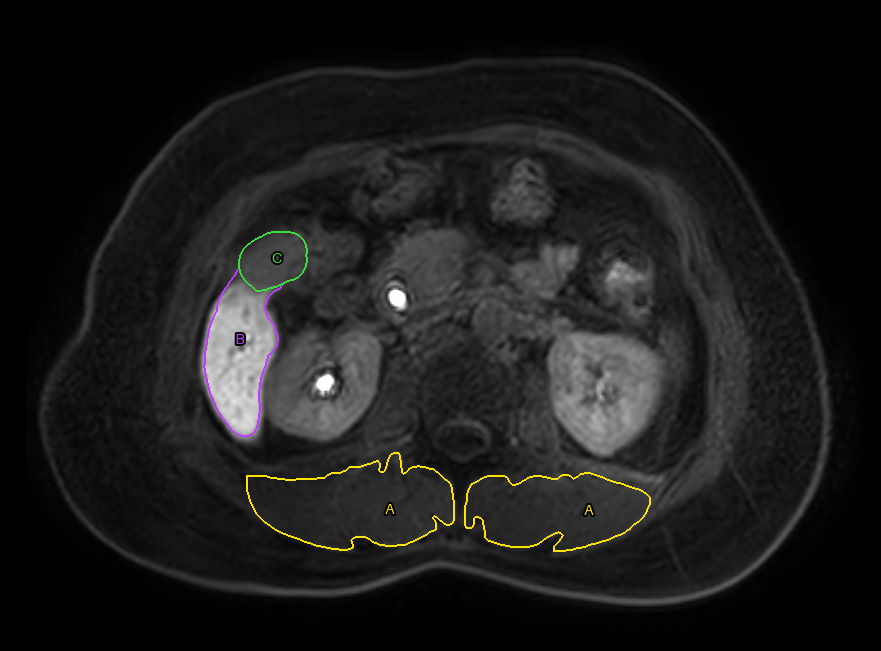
Gadoxetic acid (Gd-EOB-DTPA) enhanced liver MRI, hepatobiliary phase, axial slice, with lettered outlines.
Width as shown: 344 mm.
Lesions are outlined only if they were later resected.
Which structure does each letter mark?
A: back muscle group (paraspinal)
B: liver
C: focal liver lesion (later resected)